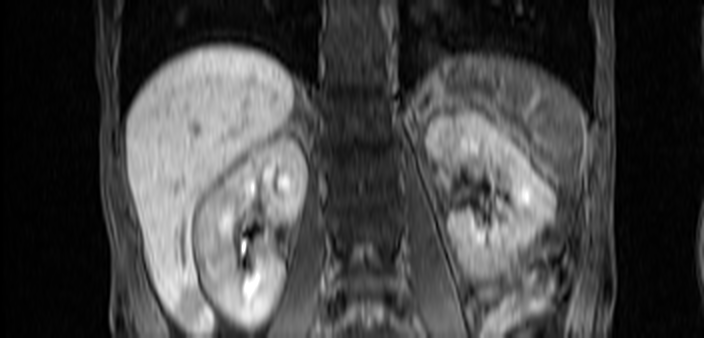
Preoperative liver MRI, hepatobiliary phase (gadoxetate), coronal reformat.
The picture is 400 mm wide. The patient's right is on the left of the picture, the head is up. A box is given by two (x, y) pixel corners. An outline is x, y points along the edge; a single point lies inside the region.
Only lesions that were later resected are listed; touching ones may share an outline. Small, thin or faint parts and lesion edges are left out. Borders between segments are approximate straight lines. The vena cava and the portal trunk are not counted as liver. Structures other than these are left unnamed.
{"liver": "outline (195, 42) (246, 42) (249, 48) (261, 48) (279, 59) (295, 85) (289, 120) (275, 126) (271, 135) (254, 147) (245, 147) (232, 163) (215, 173) (193, 207) (193, 267) (203, 299) (215, 318) (211, 337) (186, 337) (184, 328) (162, 304) (144, 262) (144, 233) (128, 178) (126, 112) (142, 88) (142, 80) (154, 74) (165, 58) (186, 53)", "spleen": "outline (503, 63) (522, 63) (525, 69) (544, 74) (567, 91) (579, 112) (577, 130) (583, 133) (577, 138) (574, 168) (552, 167) (534, 122) (510, 98)"}